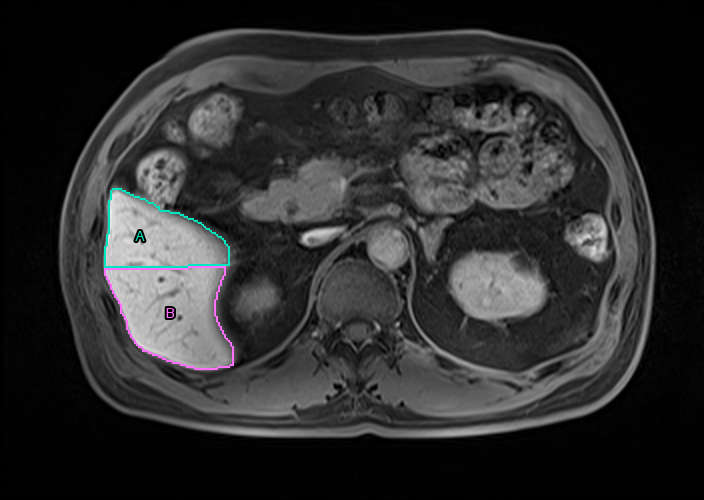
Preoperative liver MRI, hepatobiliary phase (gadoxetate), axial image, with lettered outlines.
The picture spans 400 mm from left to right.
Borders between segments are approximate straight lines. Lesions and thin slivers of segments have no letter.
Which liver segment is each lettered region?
A: segment V (right anterior section, inferior)
B: segment VI (right posterior section, inferior)